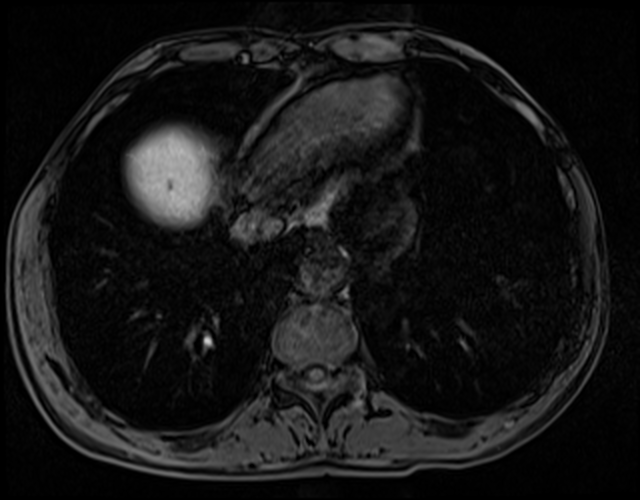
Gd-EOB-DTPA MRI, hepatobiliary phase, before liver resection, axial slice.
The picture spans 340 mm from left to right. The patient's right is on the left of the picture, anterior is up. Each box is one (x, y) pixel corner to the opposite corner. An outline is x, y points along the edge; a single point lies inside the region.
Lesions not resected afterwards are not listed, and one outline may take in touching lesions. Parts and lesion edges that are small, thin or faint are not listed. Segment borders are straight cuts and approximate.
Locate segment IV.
Outline 162,130 181,130 205,148 209,164 209,195 205,201 132,155 146,138.
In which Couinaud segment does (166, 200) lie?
Segment VIII.
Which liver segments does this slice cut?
Segments IV and VIII.
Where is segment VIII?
Outline 130,156 155,168 168,180 201,200 203,207 199,215 185,221 170,221 148,211 130,181.